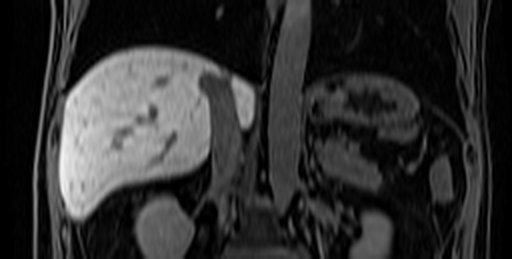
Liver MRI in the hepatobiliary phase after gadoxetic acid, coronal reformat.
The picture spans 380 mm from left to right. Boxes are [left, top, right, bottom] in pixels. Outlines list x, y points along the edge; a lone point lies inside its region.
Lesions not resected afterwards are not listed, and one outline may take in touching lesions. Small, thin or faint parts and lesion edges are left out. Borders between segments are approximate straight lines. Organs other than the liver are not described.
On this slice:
- Couinaud segment I: outline 237,77 241,81 244,81 247,85 250,85 253,90 253,116 251,118 251,124 240,124 240,118 236,112 234,82
- Couinaud segment V: outline 64,121 209,121 209,148 203,160 190,169 115,185 84,218 75,218 64,201 60,184
- Couinaud segment VII: outline 188,53 193,53 195,57 203,57 205,61 209,61 211,65 215,65 215,71 209,72 206,76 202,76 194,63 194,57 189,56
- Couinaud segment VIII: outline 140,45 163,45 165,49 185,49 187,55 193,57 193,63 201,74 201,87 209,102 209,120 64,120 66,102 72,90 94,65 98,65 104,57 118,53 120,49 138,49